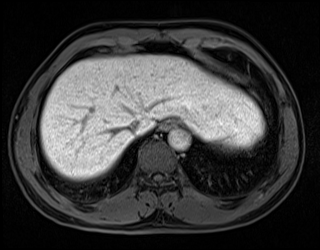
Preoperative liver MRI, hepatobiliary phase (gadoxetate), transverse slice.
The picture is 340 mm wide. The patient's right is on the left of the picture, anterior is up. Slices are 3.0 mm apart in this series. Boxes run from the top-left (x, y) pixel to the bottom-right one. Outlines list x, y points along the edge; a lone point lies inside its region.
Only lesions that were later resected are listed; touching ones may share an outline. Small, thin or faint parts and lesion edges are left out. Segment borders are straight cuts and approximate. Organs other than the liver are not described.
{"segment 1": "(145, 123)", "segment 2": "(215, 111)", "segment 4": "(126, 80)", "segment 7": "(81, 155)", "segment 8": "(73, 105)"}
No lesion that was later resected is cut by this slice.